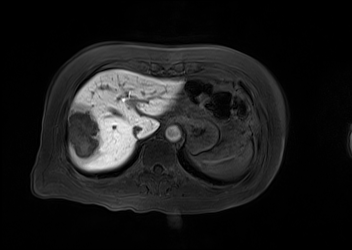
Gd-EOB-DTPA MRI, hepatobiliary phase, before liver resection, axial slice.
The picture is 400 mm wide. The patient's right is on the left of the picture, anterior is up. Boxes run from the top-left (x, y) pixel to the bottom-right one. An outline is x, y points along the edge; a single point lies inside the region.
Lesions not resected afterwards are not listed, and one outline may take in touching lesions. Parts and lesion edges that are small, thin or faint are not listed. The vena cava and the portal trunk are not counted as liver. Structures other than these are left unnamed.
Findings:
- Liver: (68, 69) to (182, 169)
- Spleen: outline 246,146 251,146 251,156 245,162 242,168 236,173 216,174 211,172 210,170 207,170 206,167 204,166 206,165 221,165 228,163 237,158 241,153 243,152
- Hepatic lesion: (69, 111) to (99, 157); longest diameter 57 mm here; darker than the surrounding parenchyma